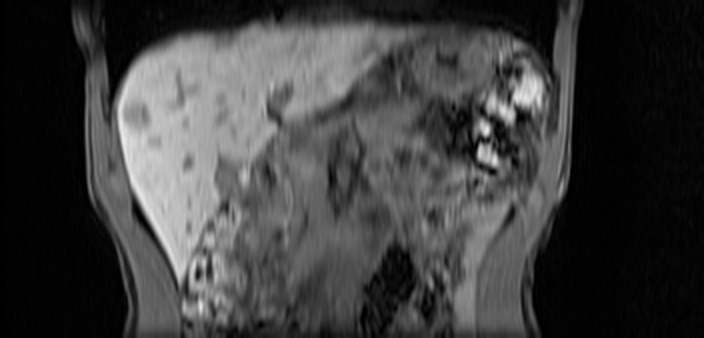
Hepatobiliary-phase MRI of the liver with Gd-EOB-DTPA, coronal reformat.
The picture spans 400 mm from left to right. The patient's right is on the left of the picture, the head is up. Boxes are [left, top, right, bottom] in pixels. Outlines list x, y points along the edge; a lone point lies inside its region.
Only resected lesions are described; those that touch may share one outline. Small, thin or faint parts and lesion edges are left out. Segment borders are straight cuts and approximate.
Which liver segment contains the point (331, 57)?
Couinaud segment II.
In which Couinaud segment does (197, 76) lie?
Couinaud segment VIII.
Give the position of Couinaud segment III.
Outline 291,95 337,95 337,98 331,99 328,105 317,105 314,110 307,110 304,115 293,115 291,120 288,120 284,112.
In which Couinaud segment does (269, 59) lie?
Couinaud segment IV.
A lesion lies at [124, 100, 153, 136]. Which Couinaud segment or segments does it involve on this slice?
Couinaud segments V and VIII.
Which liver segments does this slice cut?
Couinaud segments II, III, IV, V and VIII.